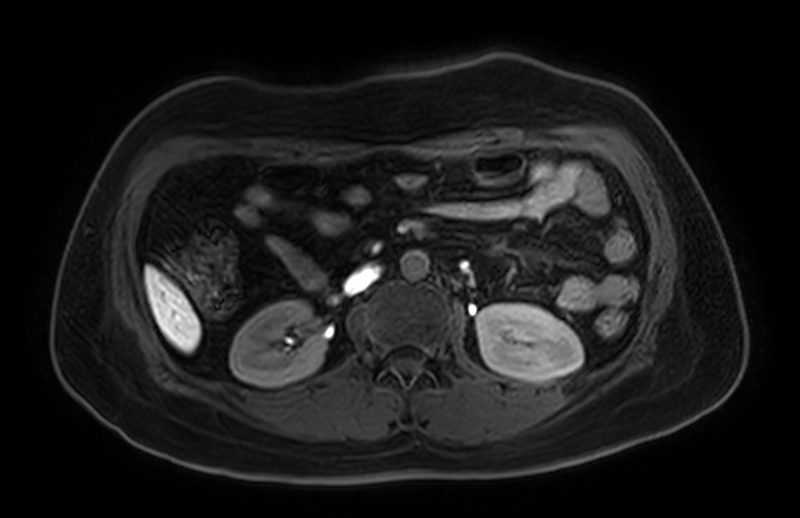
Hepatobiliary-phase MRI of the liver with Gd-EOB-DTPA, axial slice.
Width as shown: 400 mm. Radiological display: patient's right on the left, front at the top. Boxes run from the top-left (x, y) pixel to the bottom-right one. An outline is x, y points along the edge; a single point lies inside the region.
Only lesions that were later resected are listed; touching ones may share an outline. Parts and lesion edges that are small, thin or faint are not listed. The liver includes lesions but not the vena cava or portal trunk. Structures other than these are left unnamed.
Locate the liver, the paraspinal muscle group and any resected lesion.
The liver is seen at outline 148,268 153,268 175,286 195,314 199,322 199,337 191,349 178,347 162,331 146,287. Right paraspinal muscle group: outline 340,382 365,386 363,399 368,406 374,403 374,388 387,386 399,396 401,407 383,437 354,439 340,433 339,441 316,439 270,423 252,405 299,398. The left paraspinal muscle group lies at outline 456,376 491,382 504,396 508,392 557,392 561,394 561,403 537,423 513,433 494,435 486,427 485,439 438,435 422,425 410,398 424,390 451,390 456,385.
This slice passes through no resected lesion.